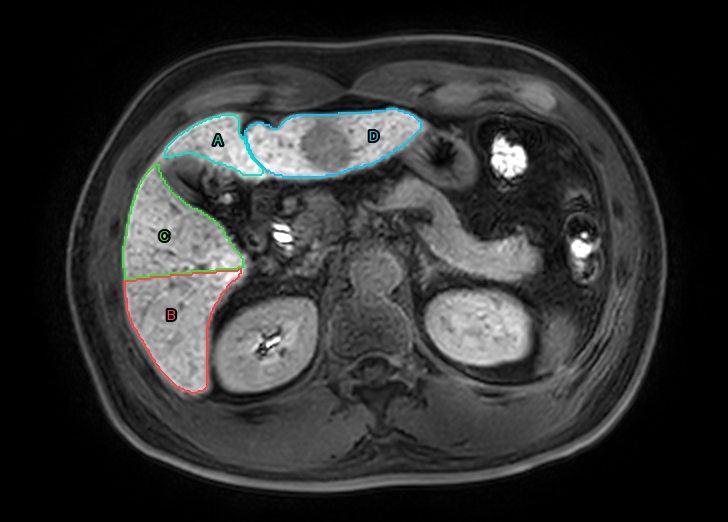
Liver MRI in the hepatobiliary phase after gadoxetic acid, axial slice, with regions outlined and lettered.
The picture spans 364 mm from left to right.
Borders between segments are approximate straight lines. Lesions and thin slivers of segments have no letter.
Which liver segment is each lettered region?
A: S4
B: S6
C: S5
D: S3